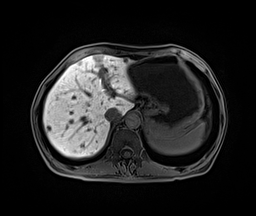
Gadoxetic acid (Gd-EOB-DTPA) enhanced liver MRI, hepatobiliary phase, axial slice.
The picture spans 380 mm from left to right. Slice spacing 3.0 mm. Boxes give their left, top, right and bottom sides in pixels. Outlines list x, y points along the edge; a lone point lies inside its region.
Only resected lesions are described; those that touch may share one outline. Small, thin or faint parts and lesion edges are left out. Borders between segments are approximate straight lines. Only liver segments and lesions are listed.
Segment I: outline (108, 97) (110, 98) (119, 97) (122, 99) (124, 99) (129, 102) (133, 103) (135, 107) (133, 107) (127, 110) (123, 114) (123, 115) (122, 115) (117, 107) (110, 106) (110, 105) (108, 103). Segment III occupies left=101, top=55, right=136, bottom=96. Segment IV occupies outline (94, 55) (100, 55) (100, 63) (102, 67) (100, 67) (96, 71) (96, 73) (100, 76) (103, 89) (107, 96) (107, 103) (109, 106) (66, 72) (66, 71) (72, 67) (77, 61) (86, 59). Segment VII is seen at outline (103, 114) (105, 114) (105, 119) (110, 122) (107, 129) (106, 137) (102, 145) (95, 152) (83, 157) (70, 157) (58, 150) (53, 145) (43, 128) (43, 126). Segment VIII is seen at outline (65, 72) (108, 107) (108, 108) (105, 110) (105, 113) (43, 125) (44, 102) (56, 81).